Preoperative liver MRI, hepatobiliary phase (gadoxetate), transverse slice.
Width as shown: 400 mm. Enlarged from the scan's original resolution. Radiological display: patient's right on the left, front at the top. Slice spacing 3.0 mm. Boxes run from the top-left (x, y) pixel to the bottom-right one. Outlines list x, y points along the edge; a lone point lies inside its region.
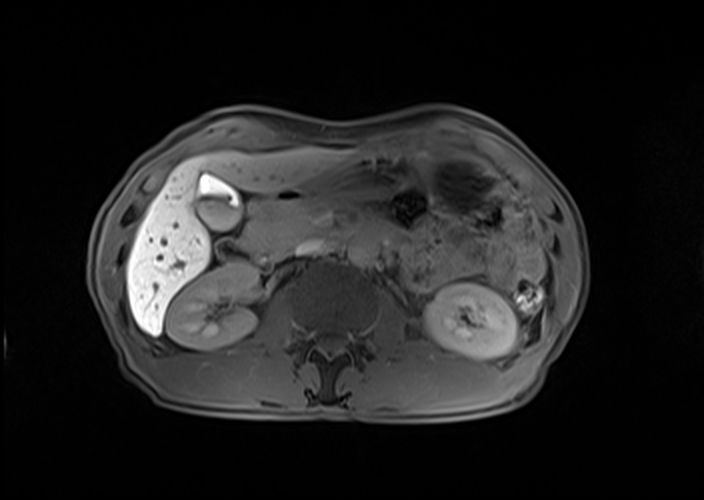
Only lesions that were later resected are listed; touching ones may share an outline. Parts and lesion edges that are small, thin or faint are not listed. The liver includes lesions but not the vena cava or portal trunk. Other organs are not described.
The liver occupies outline 296,146 359,150 359,153 311,181 281,189 242,189 225,175 200,169 193,186 193,213 209,234 209,263 169,298 163,312 161,333 157,337 146,333 130,307 126,264 144,212 170,174 180,162 208,152 237,150 251,156 283,152. Right paraspinal musculature: (166, 352) to (319, 407). The left paraspinal musculature occupies (338, 358) to (499, 407).